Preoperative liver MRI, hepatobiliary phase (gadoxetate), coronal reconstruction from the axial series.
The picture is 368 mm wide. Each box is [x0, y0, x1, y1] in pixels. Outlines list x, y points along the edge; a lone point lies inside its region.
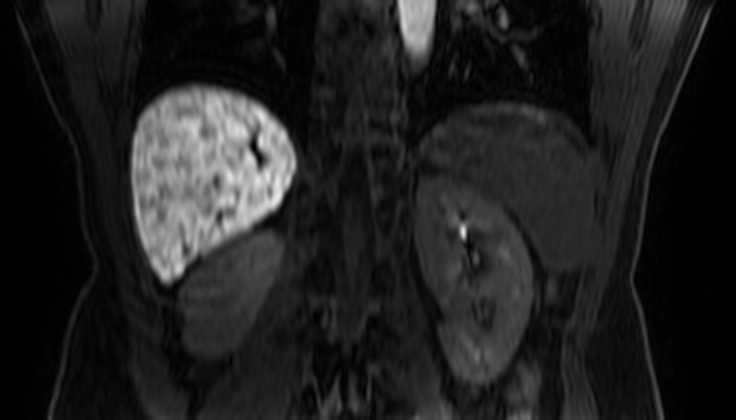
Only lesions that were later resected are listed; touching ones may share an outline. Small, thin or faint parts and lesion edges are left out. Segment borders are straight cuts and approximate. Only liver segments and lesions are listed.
Segment VI lies at [130, 184, 287, 283]. Segment VII: [130, 84, 297, 183].